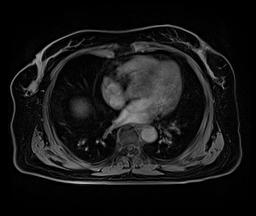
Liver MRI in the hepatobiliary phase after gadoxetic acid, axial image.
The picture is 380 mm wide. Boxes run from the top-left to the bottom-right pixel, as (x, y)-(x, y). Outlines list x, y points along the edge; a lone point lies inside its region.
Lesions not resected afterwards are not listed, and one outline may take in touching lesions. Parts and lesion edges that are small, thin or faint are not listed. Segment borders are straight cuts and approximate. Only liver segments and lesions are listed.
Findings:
- Segment 8: outline (78, 101) (83, 102) (87, 107) (86, 112) (84, 114) (78, 114) (74, 110) (74, 103)
No lesion that was later resected is cut by this slice.